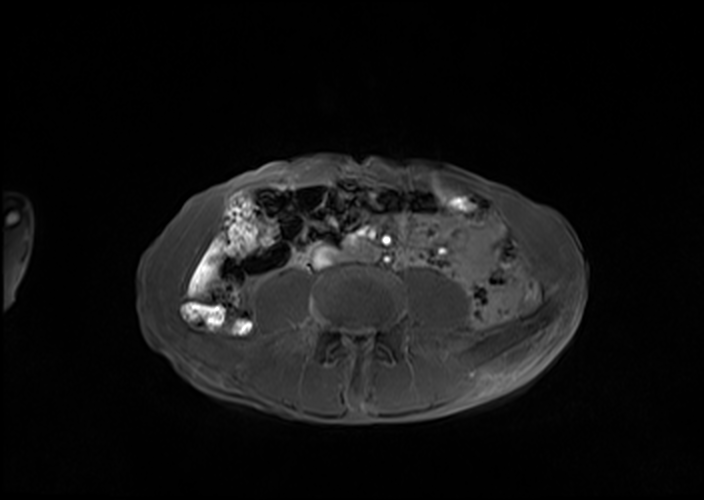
Liver MRI in the hepatobiliary phase after gadoxetic acid, axial slice.
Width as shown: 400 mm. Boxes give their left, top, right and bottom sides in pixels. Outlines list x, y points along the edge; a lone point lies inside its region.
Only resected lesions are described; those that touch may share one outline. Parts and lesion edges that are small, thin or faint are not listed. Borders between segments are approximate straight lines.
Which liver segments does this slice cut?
Segment VI.
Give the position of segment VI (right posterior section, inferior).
Outline (208, 252) (213, 252) (209, 258) (211, 273) (209, 274) (207, 281) (199, 289) (192, 289) (190, 284) (192, 283) (194, 272) (196, 271) (198, 264) (204, 259) (204, 256).